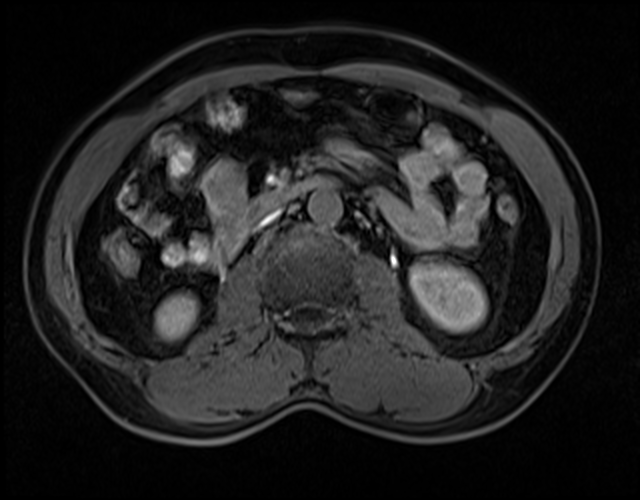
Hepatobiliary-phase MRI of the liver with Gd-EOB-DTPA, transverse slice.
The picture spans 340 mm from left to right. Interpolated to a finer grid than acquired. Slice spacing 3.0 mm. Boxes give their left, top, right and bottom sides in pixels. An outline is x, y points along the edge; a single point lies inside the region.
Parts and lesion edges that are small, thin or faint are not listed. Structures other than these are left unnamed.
Anatomy and findings:
- Right back muscle group (paraspinal): left=150, top=326, right=305, bottom=415
- Left back muscle group (paraspinal): left=314, top=328, right=471, bottom=423